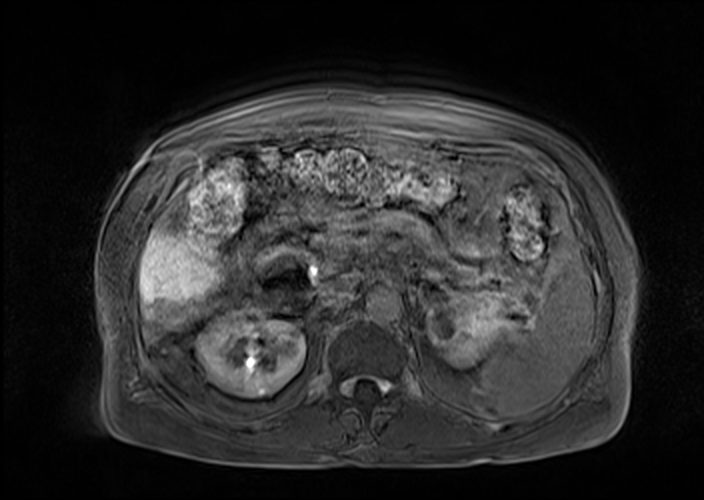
Hepatobiliary-phase MRI of the liver with Gd-EOB-DTPA, axial slice.
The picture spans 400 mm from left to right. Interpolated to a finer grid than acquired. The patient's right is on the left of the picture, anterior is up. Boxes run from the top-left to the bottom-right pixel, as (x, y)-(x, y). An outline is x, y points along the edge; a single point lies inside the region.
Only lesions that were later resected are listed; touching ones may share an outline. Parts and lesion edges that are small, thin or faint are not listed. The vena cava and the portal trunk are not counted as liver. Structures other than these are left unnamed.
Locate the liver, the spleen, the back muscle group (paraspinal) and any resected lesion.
The liver occupies (140, 224)-(219, 317). Spleen: outline (562, 248) (577, 258) (587, 307) (591, 308) (591, 327) (579, 348) (575, 369) (541, 397) (527, 403) (502, 403) (494, 387) (498, 374) (518, 355) (520, 342) (538, 329) (546, 300) (552, 295) (556, 256). The right back muscle group (paraspinal) is seen at (314, 427). Left back muscle group (paraspinal): (422, 424).